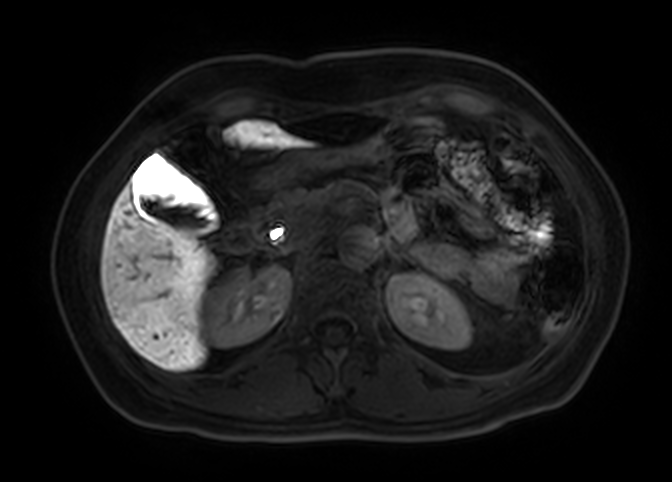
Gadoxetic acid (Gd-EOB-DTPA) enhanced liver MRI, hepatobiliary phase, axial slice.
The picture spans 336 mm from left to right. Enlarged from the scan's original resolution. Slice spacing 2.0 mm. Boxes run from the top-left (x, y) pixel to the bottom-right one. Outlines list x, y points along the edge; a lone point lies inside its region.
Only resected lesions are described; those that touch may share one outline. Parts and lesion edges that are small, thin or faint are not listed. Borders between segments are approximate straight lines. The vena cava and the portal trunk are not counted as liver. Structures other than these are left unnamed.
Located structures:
- Liver: (102, 186) to (211, 369) and (228, 122) to (305, 147)
No resected lesion lies on this slice.